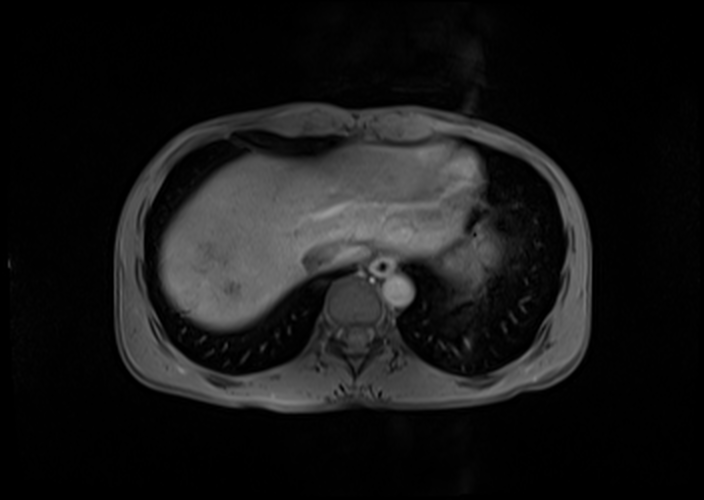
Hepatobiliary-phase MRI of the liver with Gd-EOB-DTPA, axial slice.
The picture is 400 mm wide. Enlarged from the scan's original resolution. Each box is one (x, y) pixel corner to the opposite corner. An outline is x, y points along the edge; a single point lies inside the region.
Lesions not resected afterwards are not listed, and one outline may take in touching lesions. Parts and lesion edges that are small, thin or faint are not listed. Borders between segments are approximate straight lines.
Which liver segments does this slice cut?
Segments I, IV, VII and VIII.
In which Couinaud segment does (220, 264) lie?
Segment VII.